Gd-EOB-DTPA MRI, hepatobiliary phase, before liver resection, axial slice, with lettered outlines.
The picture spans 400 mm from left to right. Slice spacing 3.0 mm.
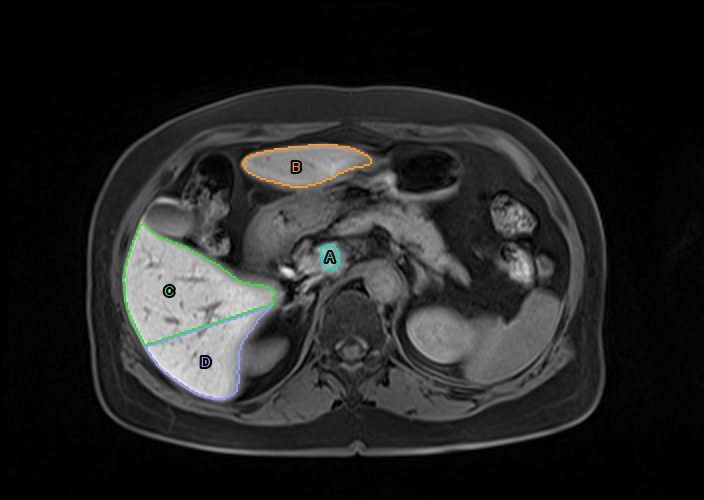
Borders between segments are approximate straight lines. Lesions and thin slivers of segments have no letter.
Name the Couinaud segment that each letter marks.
A: segment I
B: segment III
C: segment V
D: segment VI